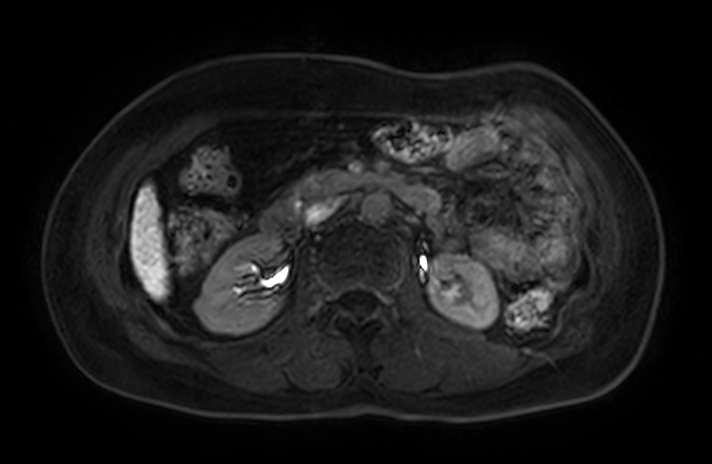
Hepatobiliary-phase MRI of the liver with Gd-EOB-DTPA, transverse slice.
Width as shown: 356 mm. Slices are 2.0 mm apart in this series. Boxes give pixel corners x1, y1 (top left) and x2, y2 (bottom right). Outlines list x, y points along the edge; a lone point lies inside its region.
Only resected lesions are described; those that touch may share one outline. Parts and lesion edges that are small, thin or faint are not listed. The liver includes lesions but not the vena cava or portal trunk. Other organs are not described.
Liver: outline 142,188 151,188 157,202 159,247 165,270 161,295 152,295 146,289 132,257 134,208. The right paraspinal muscle group occupies outline 308,330 317,330 326,338 349,340 357,346 357,359 347,368 341,385 323,391 297,385 285,391 264,391 228,377 208,361 212,350 247,352 267,348 282,338. Left paraspinal muscle group: outline 410,330 427,330 460,344 515,350 517,359 509,375 473,389 444,391 439,385 421,391 392,389 378,379 386,366 374,359 372,344 388,338 401,340 404,332 409,334.
No resected lesion lies on this slice.